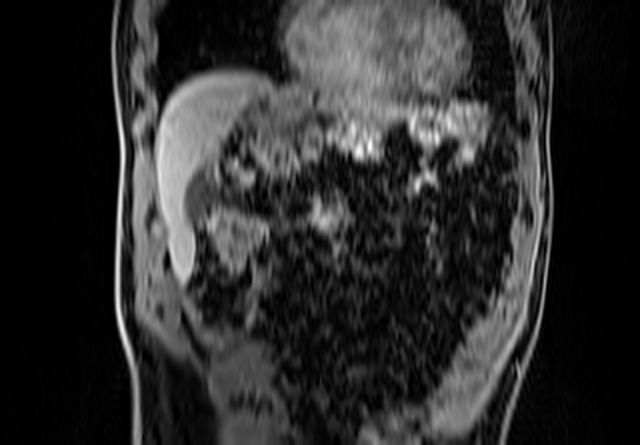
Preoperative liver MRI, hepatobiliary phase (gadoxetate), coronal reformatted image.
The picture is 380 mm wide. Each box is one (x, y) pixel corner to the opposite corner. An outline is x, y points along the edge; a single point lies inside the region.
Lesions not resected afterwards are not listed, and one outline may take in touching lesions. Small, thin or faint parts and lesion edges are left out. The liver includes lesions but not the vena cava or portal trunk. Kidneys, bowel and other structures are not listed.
{"liver": "outline 211,66 252,66 262,71 271,82 271,99 247,107 221,142 220,161 199,166 191,173 181,211 193,228 195,261 181,287 172,266 158,200 156,122 162,102 174,87", "liver lesion": "outline 247,81 262,81 265,86 269,87 271,99 265,100 262,105 247,105; measuring 18 mm on this slice"}